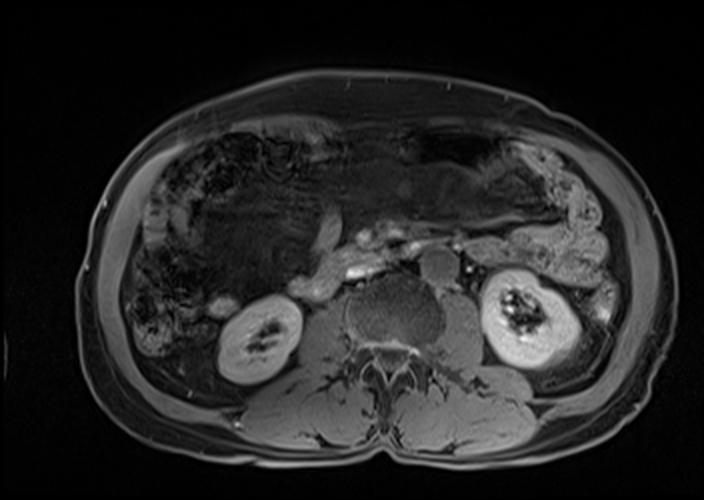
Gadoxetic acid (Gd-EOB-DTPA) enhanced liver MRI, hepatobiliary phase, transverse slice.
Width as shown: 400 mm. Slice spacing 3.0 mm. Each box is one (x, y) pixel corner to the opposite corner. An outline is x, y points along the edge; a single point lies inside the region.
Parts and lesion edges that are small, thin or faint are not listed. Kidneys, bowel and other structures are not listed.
The right back muscle group (paraspinal) occupies (238, 378) to (369, 449). The left back muscle group (paraspinal) is seen at (390, 374) to (531, 453).